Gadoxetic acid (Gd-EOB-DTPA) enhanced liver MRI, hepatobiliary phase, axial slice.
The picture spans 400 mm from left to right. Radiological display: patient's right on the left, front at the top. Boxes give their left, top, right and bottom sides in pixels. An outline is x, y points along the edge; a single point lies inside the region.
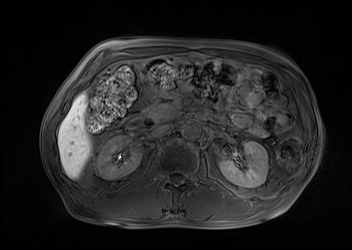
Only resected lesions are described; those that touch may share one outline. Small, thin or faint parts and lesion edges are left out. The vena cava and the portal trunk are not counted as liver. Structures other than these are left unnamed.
Anatomy and findings:
- Liver: left=58, top=93, right=89, bottom=178
- Right paraspinal muscle group: left=96, top=185, right=170, bottom=218
- Left paraspinal muscle group: left=179, top=183, right=249, bottom=219
No lesion that was later resected is cut by this slice.